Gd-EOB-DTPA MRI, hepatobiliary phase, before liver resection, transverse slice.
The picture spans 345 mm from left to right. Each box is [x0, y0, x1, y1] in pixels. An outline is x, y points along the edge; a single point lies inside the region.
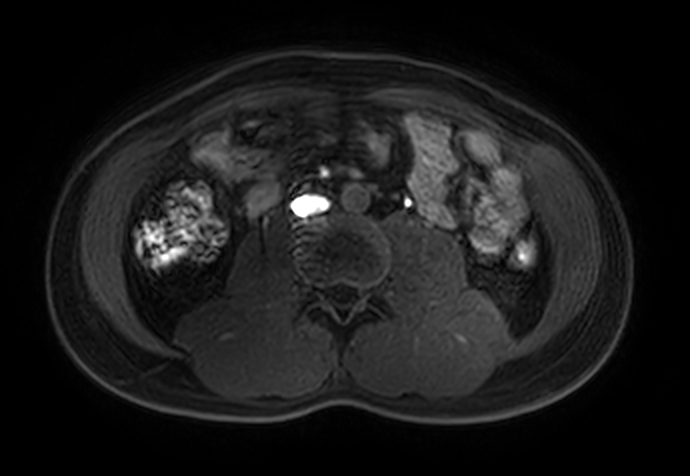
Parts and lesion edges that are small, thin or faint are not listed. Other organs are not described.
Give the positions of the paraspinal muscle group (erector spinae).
The right paraspinal muscle group (erector spinae) lies at outline 278,312 291,316 290,330 300,322 313,322 331,334 331,369 319,387 299,397 258,393 253,397 226,399 196,377 194,364 202,354 231,342. The left paraspinal muscle group (erector spinae) lies at outline 402,312 413,312 424,324 447,334 474,356 489,360 491,373 487,379 469,393 430,397 408,391 401,399 392,399 362,385 348,369 358,330 372,322 399,318.